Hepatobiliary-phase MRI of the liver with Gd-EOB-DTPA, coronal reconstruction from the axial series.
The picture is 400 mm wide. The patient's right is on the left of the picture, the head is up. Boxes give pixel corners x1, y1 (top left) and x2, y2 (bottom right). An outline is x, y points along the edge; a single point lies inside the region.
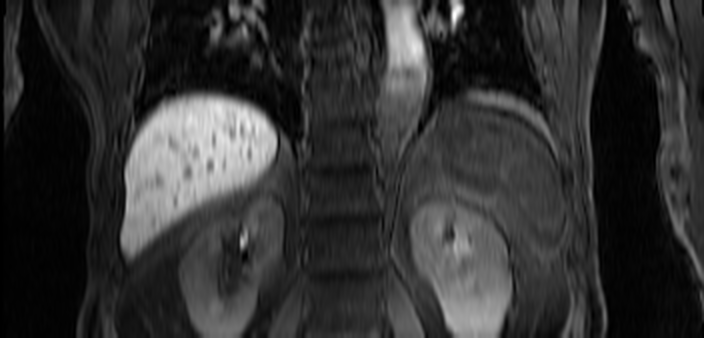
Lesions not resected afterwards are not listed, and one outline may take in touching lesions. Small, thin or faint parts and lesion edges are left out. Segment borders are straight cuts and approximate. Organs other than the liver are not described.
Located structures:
- Couinaud segment II: (493, 100)
- Couinaud segment VI: outline 126,180 255,180 255,183 248,189 233,189 222,200 207,200 198,210 191,210 188,216 182,216 172,226 165,226 160,237 153,237 141,252 135,252 129,258 120,236 126,215
- Couinaud segment VII: outline 181,95 230,95 233,100 244,100 247,106 254,106 266,116 275,133 275,151 269,172 262,179 126,179 128,159 132,157 134,143 148,117
No resected lesion lies on this slice.